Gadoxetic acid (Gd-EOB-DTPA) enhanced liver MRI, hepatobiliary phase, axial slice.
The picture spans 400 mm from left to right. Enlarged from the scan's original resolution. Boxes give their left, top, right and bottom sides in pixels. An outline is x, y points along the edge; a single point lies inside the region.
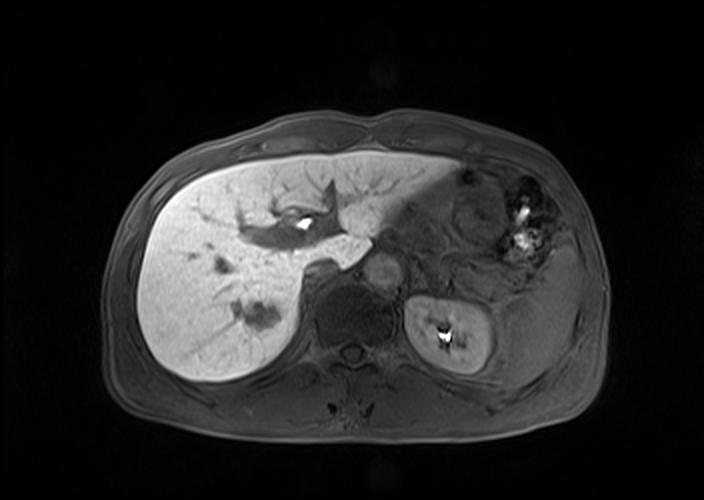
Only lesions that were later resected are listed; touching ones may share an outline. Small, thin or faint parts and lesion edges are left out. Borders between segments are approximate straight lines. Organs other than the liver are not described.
Segment I lies at (346, 250). Segment III lies at (370, 186). Segment IV lies at (296, 195). Segment VII: (209, 324). Segment VIII is seen at (207, 220). The focal liver lesion occupies left=242, top=296, right=281, bottom=333, lying in segment VII, measuring 23 mm on this slice, hypointense relative to the liver.